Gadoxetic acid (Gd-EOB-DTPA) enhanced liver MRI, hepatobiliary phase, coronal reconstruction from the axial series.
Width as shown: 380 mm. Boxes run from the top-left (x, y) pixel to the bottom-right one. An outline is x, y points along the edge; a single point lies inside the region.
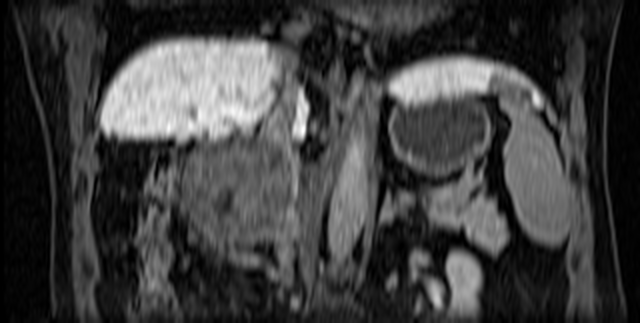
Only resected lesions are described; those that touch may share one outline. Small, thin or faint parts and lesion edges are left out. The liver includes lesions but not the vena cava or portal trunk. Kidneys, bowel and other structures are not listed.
The liver is seen at (102, 40) to (309, 256) and (390, 56) to (537, 105). The spleen occupies (508, 106) to (569, 246). Hepatic lesion 1: (182, 121) to (305, 256), 100 mm across on this slice, hypointense relative to the liver. Hepatic lesion 2 is seen at (484, 61) to (537, 105), measuring 34 mm on this slice, hypointense to the surrounding liver.